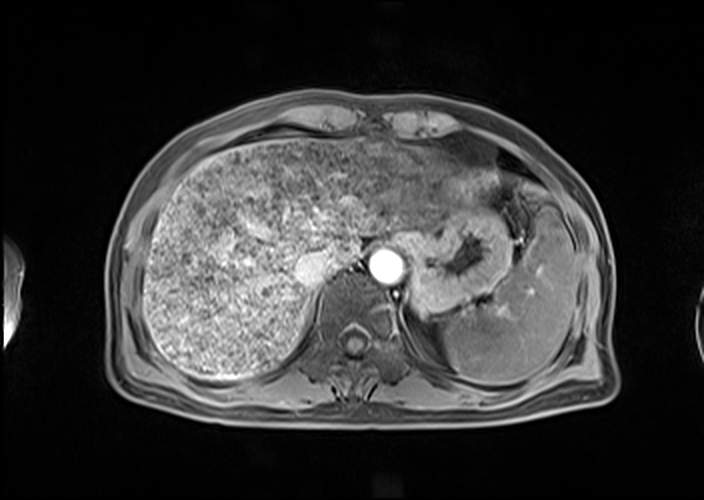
Gadoxetic acid (Gd-EOB-DTPA) enhanced liver MRI, hepatobiliary phase, transverse slice.
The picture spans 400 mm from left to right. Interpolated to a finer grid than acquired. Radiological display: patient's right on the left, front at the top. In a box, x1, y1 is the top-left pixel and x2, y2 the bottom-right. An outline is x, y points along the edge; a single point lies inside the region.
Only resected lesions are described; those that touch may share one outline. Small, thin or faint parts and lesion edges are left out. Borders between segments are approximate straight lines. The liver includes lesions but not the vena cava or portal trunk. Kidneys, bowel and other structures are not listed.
Anatomy and findings:
- Liver: x1=144 y1=140 x2=487 y2=379
- Spleen: outline 544,218 559,226 571,264 567,315 559,337 533,369 517,377 470,375 448,359 444,332 456,320 487,320 502,309 500,292 530,257 538,224
No lesion that was later resected is cut by this slice.